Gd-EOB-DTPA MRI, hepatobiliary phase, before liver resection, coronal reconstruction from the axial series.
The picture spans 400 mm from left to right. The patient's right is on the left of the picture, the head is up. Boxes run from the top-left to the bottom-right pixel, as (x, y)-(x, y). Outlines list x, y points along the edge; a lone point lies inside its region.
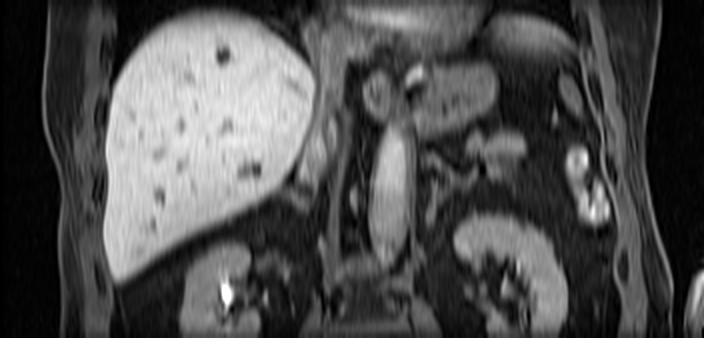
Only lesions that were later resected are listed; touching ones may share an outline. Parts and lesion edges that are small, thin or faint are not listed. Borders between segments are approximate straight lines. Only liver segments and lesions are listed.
S2 lies at (428, 69). S5 occupies outline (105, 142) (301, 146) (279, 188) (266, 200) (249, 205) (240, 216) (205, 226) (196, 237) (177, 242) (145, 263) (124, 284) (115, 284) (104, 252) (108, 194). S8 occupies outline (188, 11) (241, 11) (243, 16) (250, 16) (260, 26) (274, 32) (287, 48) (293, 48) (315, 85) (313, 109) (302, 142) (106, 141) (110, 101) (120, 70) (141, 42) (146, 42) (169, 21) (186, 16).
This slice passes through no resected lesion.